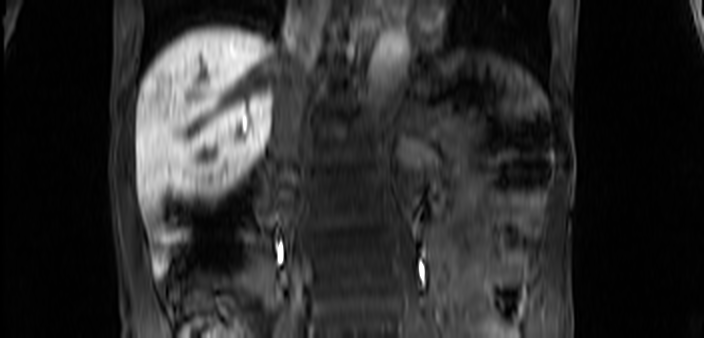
Gadoxetic acid (Gd-EOB-DTPA) enhanced liver MRI, hepatobiliary phase, coronal reconstruction from the axial series.
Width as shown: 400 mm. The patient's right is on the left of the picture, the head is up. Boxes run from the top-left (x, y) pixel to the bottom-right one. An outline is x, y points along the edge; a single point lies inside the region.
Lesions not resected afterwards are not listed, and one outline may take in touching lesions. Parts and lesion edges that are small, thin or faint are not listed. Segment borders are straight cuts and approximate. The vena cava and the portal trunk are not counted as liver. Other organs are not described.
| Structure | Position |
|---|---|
| liver | (134, 26) to (283, 279) |